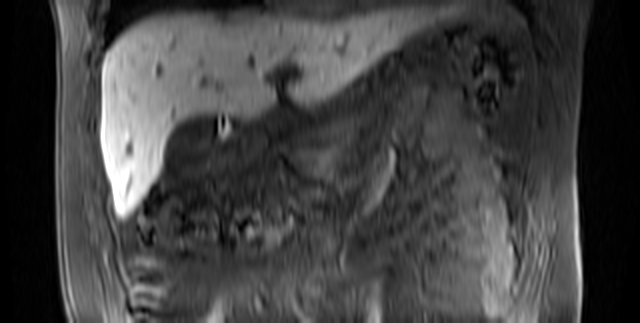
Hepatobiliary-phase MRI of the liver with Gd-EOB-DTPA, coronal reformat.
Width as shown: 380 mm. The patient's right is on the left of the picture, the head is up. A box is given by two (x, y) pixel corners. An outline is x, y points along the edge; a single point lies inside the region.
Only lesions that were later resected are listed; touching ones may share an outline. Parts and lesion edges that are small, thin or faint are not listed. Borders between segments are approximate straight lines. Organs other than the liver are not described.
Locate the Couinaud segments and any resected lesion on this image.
Segment 2 lies at (282, 5)-(461, 66). Segment 3: (288, 67)-(365, 102). Segment 4 occupies (200, 15)-(281, 117). Segment 5 lies at (102, 113)-(193, 214). Segment 8 occupies (102, 5)-(201, 112).
This slice passes through no resected lesion.